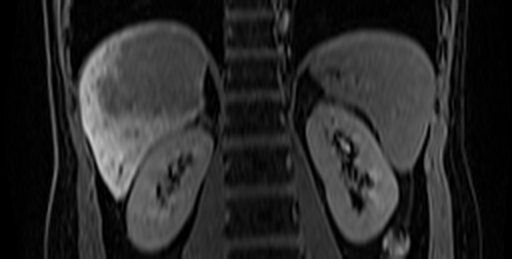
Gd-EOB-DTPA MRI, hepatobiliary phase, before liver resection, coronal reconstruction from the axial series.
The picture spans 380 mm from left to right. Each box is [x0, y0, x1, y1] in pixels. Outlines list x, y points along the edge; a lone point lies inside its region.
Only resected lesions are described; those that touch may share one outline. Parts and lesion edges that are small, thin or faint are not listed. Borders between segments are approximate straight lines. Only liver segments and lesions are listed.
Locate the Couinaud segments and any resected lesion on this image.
Couinaud segment VI lies at (120, 137). Couinaud segment VII: (154, 66). The focal liver lesion lies at [98, 20, 207, 116], in Couinaud segment VII, 89 mm across on this slice, darker than the surrounding parenchyma.